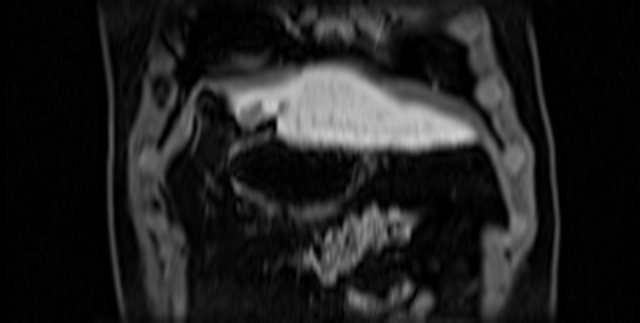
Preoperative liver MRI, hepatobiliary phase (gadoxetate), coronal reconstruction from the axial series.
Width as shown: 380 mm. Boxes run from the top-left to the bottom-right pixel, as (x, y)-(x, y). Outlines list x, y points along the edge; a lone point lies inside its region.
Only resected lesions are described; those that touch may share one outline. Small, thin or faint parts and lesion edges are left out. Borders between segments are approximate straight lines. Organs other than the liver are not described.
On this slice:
- Couinaud segment II: outline (320, 66) (347, 66) (349, 71) (355, 71) (357, 76) (362, 76) (371, 86) (376, 86) (403, 106) (422, 106) (425, 111) (436, 111) (437, 115) (282, 115) (312, 84)
- Couinaud segment III: (278, 116)-(469, 150)
- Couinaud segment IV: outline (310, 66) (319, 66) (317, 74) (299, 99) (281, 115) (265, 115) (254, 125) (240, 124) (238, 112) (232, 104) (237, 91) (278, 86) (291, 76) (300, 76)